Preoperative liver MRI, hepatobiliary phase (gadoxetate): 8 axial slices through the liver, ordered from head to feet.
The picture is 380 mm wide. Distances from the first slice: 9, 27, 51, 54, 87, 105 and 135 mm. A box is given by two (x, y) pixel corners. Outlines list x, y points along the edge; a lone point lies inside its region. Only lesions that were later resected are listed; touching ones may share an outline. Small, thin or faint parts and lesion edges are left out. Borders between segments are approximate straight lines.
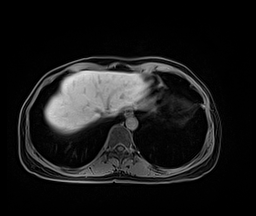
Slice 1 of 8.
Shows segments II, IV, VII and VIII.
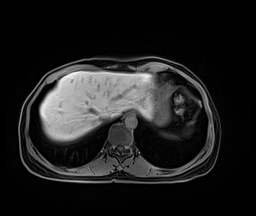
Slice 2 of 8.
Shows segments I, II, IV, VII and VIII.
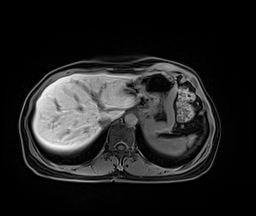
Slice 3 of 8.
Shows segments I, III, IV, VII and VIII.
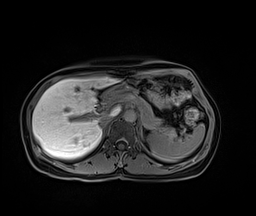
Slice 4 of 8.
Shows segments I, III, IV, V and VI. Liver lesion at (74, 85)-(80, 92), located in segment IV, 12 mm across on this slice, hypointense relative to the liver.
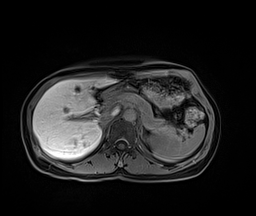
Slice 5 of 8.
Shows segments III, IV, V and VI. Liver lesion at (74, 85)-(80, 92), lying in segment IV, 13 mm across on this slice, hypointense relative to the liver.
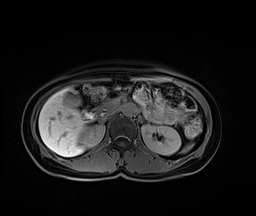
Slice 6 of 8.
Shows segments V and VI.
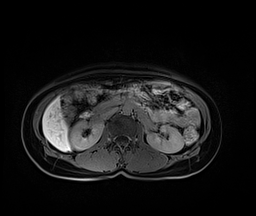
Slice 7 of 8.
Shows the liver.
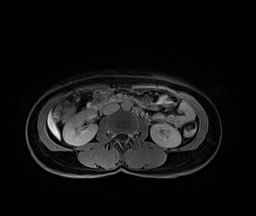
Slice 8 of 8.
Shows segment VI.
Impression: liver lesion in segment IV, up to 13 mm across; later resected. Pathology result on record: hepatic angiomyolipoma.